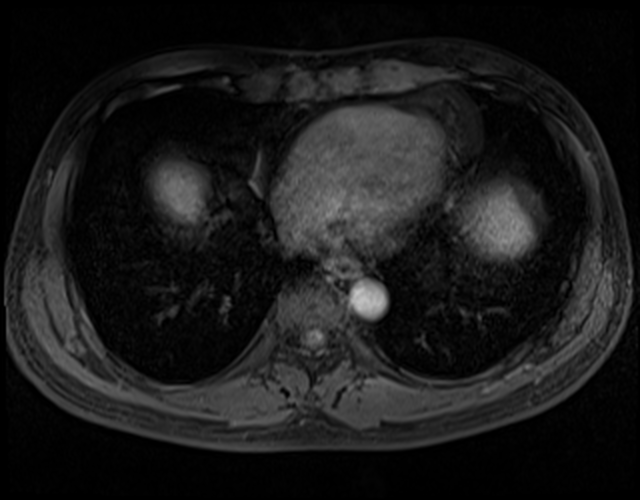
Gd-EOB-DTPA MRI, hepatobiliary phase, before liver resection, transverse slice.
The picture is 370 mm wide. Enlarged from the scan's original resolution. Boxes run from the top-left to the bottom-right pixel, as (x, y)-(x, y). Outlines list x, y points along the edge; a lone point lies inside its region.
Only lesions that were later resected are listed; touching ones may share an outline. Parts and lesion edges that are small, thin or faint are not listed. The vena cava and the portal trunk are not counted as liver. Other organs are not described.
The liver is seen at outline (168, 166) (183, 166) (199, 178) (199, 205) (193, 213) (180, 213) (160, 197) (156, 178) and outline (494, 186) (509, 186) (533, 224) (531, 243) (513, 255) (488, 253) (464, 227) (464, 214).
This slice passes through no resected lesion.